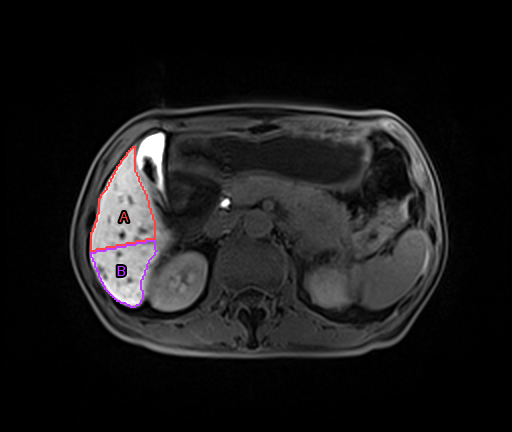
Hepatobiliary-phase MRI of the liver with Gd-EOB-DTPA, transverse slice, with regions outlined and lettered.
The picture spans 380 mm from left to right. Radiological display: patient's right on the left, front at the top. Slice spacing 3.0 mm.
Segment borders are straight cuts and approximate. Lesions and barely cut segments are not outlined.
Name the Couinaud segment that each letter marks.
A: segment V
B: segment VI